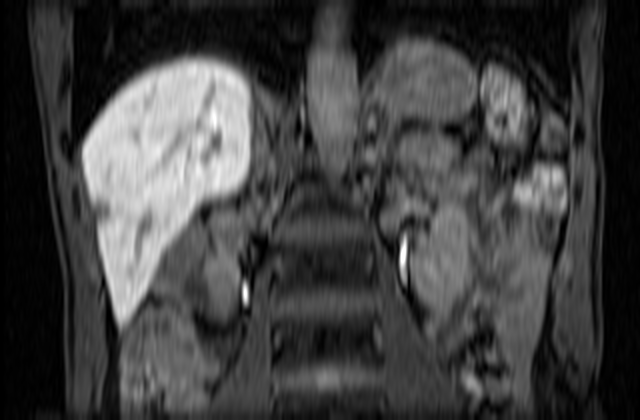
Hepatobiliary-phase MRI of the liver with Gd-EOB-DTPA, coronal reformat.
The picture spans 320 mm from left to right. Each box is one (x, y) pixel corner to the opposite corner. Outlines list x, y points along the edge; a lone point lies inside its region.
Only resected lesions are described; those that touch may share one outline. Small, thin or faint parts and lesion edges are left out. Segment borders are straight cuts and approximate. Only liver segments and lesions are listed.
Segment VI lies at (144, 192). Segment VII: (196, 99). The liver lesion is seen at (92, 196) to (109, 223), located in segment VI, longest diameter 16 mm here, hypointense relative to the liver.